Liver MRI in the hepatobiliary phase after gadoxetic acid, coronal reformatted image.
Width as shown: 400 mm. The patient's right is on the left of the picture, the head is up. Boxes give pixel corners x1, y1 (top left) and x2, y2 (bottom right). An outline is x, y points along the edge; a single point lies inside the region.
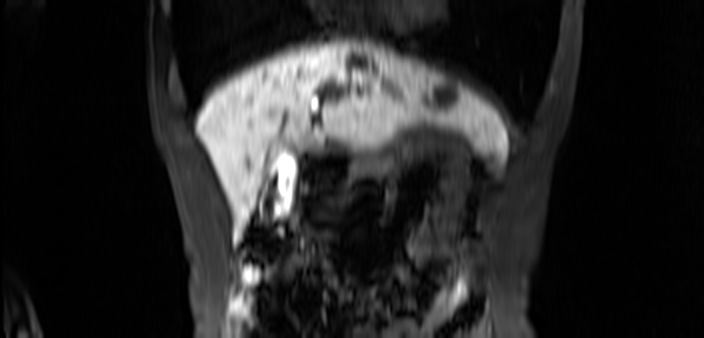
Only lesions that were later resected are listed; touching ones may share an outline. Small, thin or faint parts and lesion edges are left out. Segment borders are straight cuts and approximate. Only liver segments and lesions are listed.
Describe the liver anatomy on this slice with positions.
Couinaud segment II: x1=338 y1=37 x2=487 y2=99. Couinaud segment III is seen at x1=320 y1=100 x2=509 y2=157. Couinaud segment IV: outline 333,37 347,37 343,48 349,59 345,88 340,89 338,83 319,83 316,89 309,89 307,109 311,114 305,135 283,137 294,48 304,48 307,42 330,42. Couinaud segment V lies at outline 196,127 285,127 281,133 283,141 274,142 269,149 261,170 257,204 236,242 236,217 224,194 210,149 196,135. Couinaud segment VIII lies at x1=196 y1=48 x2=293 y2=126. The lesion occupies x1=430 y1=79 x2=461 y2=105, lying in Couinaud segment II, partly also Couinaud segment III, measuring 20 mm on this slice, darker than the surrounding parenchyma.